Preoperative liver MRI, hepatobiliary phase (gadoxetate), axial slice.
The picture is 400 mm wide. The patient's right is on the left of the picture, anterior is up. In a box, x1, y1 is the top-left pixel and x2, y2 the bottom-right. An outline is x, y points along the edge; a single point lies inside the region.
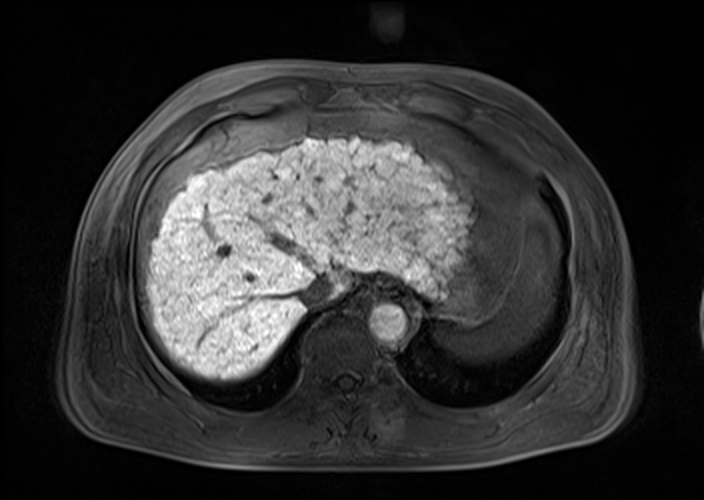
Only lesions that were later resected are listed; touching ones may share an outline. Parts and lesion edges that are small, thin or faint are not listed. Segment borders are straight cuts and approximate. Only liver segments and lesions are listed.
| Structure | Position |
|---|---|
| segment I | outline 334,270 339,270 342,274 345,274 349,280 349,287 344,289 337,297 332,297 330,295 330,292 334,289 334,282 330,279 330,272 333,272 |
| segment II | outline 392,136 407,138 424,156 455,168 479,204 479,213 469,234 469,269 451,278 443,299 422,295 399,273 356,269 330,261 310,140 383,140 |
| segment IV | outline 306,138 309,138 331,266 329,271 314,269 190,183 202,174 227,170 256,154 279,154 |
| segment VII | outline 292,298 303,304 303,317 265,365 239,379 208,379 190,373 166,347 156,327 154,308 |
| segment VIII | outline 188,184 193,184 309,264 317,270 317,279 291,299 152,307 146,287 152,240 162,227 168,202 |